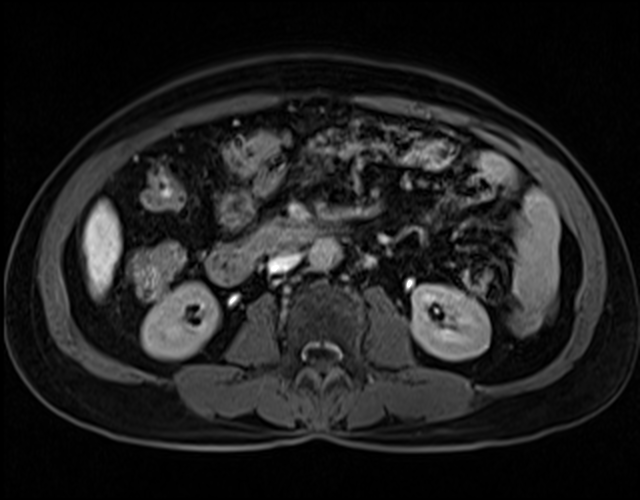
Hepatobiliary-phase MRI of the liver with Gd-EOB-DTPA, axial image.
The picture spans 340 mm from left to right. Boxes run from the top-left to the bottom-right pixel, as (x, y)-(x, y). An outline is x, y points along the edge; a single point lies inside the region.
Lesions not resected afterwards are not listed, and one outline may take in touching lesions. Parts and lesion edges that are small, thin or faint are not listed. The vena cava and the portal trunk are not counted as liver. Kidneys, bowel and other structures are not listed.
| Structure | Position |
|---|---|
| liver | (86, 204)-(119, 293) |
| right back muscle group (paraspinal) | (178, 374)-(311, 427) |
| left back muscle group (paraspinal) | (324, 378)-(469, 429) |